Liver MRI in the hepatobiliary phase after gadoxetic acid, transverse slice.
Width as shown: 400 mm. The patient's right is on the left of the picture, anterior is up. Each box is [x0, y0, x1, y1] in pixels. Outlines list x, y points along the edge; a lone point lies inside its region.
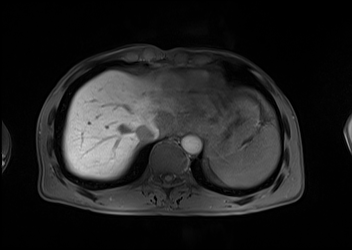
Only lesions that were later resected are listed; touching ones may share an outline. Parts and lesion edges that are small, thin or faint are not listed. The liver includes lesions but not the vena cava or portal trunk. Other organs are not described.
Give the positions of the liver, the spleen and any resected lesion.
The liver lies at [65, 70, 209, 179]. The spleen is seen at [211, 127, 276, 185]. The hepatic lesion is seen at [152, 95, 207, 132], measuring 64 mm on this slice.